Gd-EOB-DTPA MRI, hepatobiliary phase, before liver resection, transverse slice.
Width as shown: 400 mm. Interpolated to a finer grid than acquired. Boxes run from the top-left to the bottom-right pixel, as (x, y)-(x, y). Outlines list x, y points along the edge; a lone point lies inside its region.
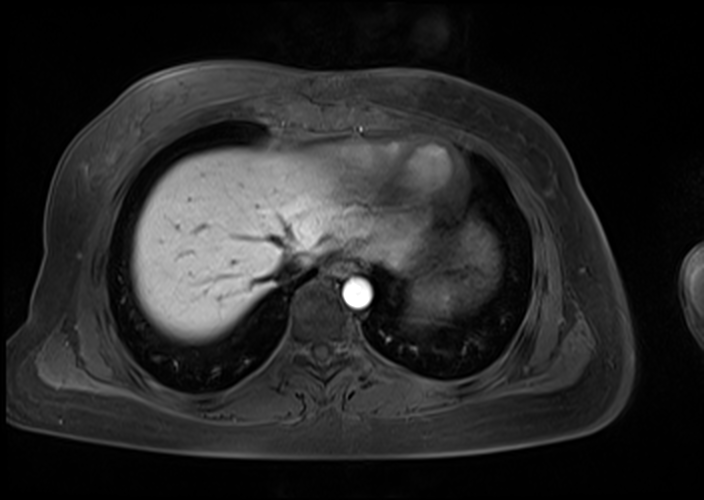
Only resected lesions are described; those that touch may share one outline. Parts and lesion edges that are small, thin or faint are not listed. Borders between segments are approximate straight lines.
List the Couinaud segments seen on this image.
Segments II, IV, VII and VIII.
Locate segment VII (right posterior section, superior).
Outline (270, 278) (269, 285) (254, 297) (227, 327) (209, 337) (188, 339) (174, 335) (162, 327) (148, 311) (150, 308).
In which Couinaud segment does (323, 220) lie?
Segment II (left lateral section, superior).